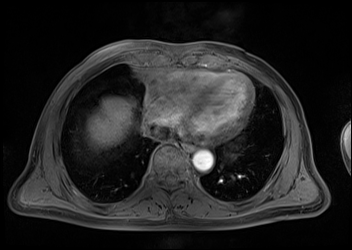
Liver MRI in the hepatobiliary phase after gadoxetic acid, transverse slice.
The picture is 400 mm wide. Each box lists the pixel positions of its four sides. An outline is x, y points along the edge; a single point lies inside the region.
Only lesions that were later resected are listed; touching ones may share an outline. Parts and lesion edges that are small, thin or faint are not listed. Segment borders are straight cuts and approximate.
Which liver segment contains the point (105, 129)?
Couinaud segment VIII.
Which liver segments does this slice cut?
Couinaud segments IV and VIII.
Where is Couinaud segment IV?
Outline (116, 104) (122, 104) (126, 108) (128, 113) (128, 118) (127, 119) (128, 123) (125, 122) (115, 115) (104, 109) (106, 106) (113, 106).